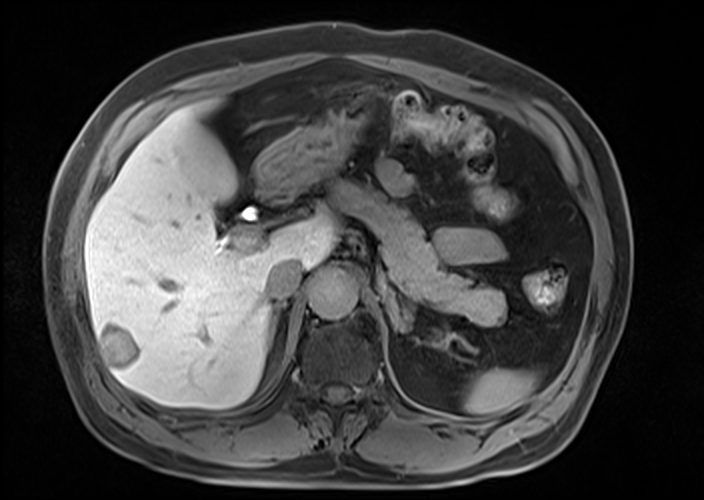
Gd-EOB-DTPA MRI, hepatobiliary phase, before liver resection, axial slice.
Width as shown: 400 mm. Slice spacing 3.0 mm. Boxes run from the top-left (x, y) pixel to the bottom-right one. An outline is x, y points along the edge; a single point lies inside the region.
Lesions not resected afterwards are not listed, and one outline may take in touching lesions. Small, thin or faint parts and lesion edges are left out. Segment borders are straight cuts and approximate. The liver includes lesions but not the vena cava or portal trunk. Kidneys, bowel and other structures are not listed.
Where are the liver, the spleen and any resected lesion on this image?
The liver lies at outline 184,108 199,111 179,159 211,200 215,237 224,250 236,256 261,254 278,230 316,216 325,216 333,226 331,249 313,267 286,259 269,268 261,292 267,308 261,371 253,391 227,407 168,405 122,383 100,355 90,307 86,277 90,220 138,144 168,116. Spleen: outline 492,372 525,374 531,380 531,387 529,391 512,399 507,405 499,409 470,409 468,407 470,390 474,389 474,384 478,381 478,378 487,376. Focal liver lesion: outline 106,322 117,322 125,326 141,350 137,361 125,371 106,365 100,355 98,338, in Couinaud segment VI, measuring 30 mm on this slice, hypointense to the surrounding liver.